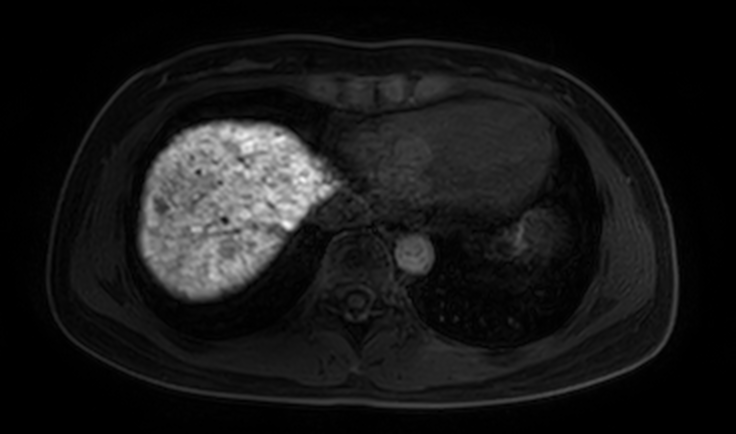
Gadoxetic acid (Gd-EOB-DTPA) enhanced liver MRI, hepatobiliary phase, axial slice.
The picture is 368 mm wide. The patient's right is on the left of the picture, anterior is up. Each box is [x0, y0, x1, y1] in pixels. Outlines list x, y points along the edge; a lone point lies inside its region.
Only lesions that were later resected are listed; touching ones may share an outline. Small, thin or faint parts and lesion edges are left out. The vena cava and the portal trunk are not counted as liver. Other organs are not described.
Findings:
- Liver: [140, 122, 325, 297]
- Lesion: [498, 240, 515, 257] and [524, 214, 569, 259]; measuring 24 mm on this slice (largest piece)